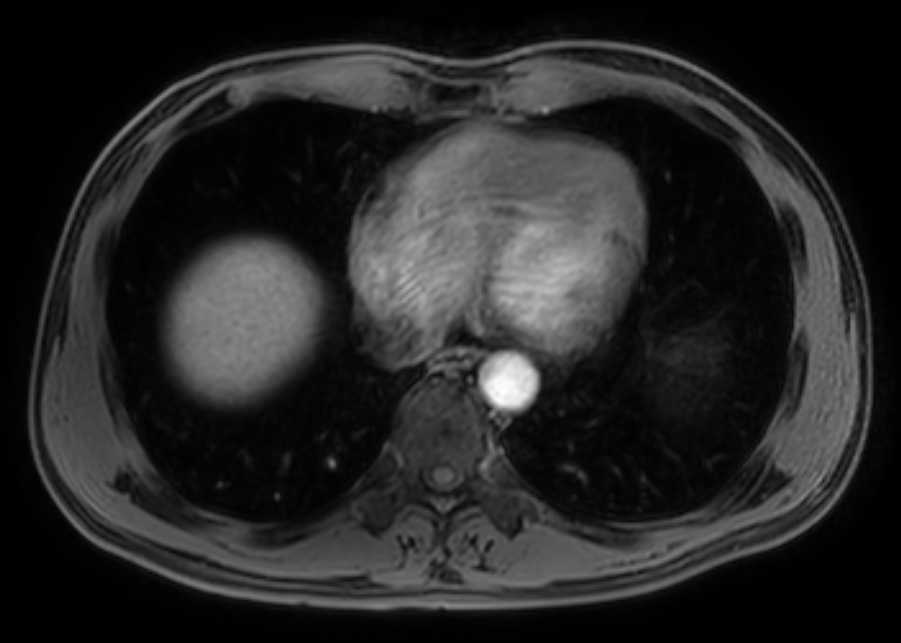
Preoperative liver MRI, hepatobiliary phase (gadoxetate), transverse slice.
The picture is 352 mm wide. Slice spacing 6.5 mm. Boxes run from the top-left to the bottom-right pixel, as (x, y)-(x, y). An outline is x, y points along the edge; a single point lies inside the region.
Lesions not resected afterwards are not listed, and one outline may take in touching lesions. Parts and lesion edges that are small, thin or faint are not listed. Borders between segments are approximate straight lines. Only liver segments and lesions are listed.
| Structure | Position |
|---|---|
| segment IV (left medial section) | outline (249, 241) (275, 245) (302, 266) (314, 289) (312, 317) (192, 270) (213, 251) |
| segment VIII (right anterior section, superior) | outline (191, 270) (312, 318) (304, 351) (272, 381) (203, 393) (195, 389) (181, 374) (169, 342) (173, 299) |
No resected lesion lies on this slice.